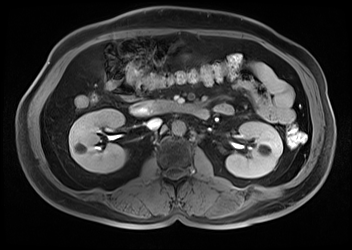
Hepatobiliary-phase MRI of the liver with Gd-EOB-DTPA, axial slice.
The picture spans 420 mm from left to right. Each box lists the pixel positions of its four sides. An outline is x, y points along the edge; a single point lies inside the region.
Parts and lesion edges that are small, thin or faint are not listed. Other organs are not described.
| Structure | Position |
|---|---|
| right paraspinal muscle group | outline (154, 184) (159, 185) (161, 188) (163, 185) (169, 185) (172, 187) (174, 198) (168, 201) (168, 210) (166, 214) (138, 217) (127, 214) (119, 210) (114, 205) (113, 199) (119, 193) (131, 188) (145, 187) |
| left paraspinal muscle group | outline (185, 183) (189, 186) (202, 183) (219, 192) (233, 192) (243, 198) (244, 204) (231, 213) (217, 217) (188, 213) (179, 193) |